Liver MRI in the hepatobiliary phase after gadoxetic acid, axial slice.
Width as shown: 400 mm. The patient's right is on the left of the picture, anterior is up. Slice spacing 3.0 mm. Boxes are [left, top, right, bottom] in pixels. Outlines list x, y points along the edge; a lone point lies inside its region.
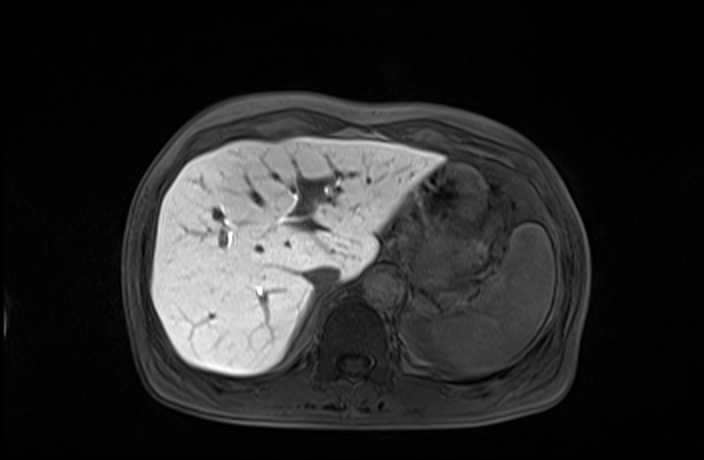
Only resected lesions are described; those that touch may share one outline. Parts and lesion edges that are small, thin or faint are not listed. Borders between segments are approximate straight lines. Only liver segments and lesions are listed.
Segment I occupies outline 316,232 349,232 373,236 379,242 379,247 373,261 363,273 351,281 340,283 337,269 310,269 304,259 302,246. Segment II lies at outline 308,138 413,146 443,156 445,161 405,192 403,201 377,235 328,231 316,221. Segment IV: outline 302,136 307,138 315,200 317,231 311,237 306,237 214,153 236,142 279,146. Segment VII: outline 154,278 307,278 313,291 287,351 277,365 249,377 226,377 188,363 176,351 152,295. Segment VIII lies at outline 202,154 215,154 221,158 307,238 301,253 311,271 305,277 154,277 154,244 162,200 184,164.
This slice passes through no resected lesion.